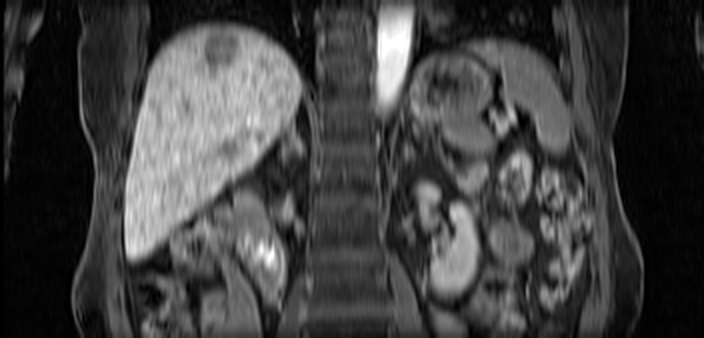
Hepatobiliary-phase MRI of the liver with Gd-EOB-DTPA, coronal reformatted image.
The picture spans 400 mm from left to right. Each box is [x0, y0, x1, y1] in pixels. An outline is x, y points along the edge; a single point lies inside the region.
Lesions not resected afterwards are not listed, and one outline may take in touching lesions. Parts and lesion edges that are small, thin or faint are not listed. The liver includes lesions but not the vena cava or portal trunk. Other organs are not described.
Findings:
- Liver: outline 191,26 254,26 287,54 299,80 299,98 289,125 252,168 246,173 237,173 228,184 221,184 215,194 209,194 183,217 178,226 173,226 151,252 131,263 126,257 124,191 144,80 154,59 169,42 181,32 188,32
- Spleen: outline 453,116 478,116 477,130 489,133 489,146 467,147 465,142 459,142 456,136 451,136 450,128 456,125 452,120 and outline 512,48 531,48 533,53 538,53 537,61 543,64 553,88 561,96 559,104 565,117 565,141 558,147 546,146 538,135 534,117 514,98 506,83 504,54 510,53
- Hepatic lesion: outline 211,32 230,32 235,38 237,56 230,68 208,67 204,48; measuring 24 mm on this slice; darker than the surrounding parenchyma